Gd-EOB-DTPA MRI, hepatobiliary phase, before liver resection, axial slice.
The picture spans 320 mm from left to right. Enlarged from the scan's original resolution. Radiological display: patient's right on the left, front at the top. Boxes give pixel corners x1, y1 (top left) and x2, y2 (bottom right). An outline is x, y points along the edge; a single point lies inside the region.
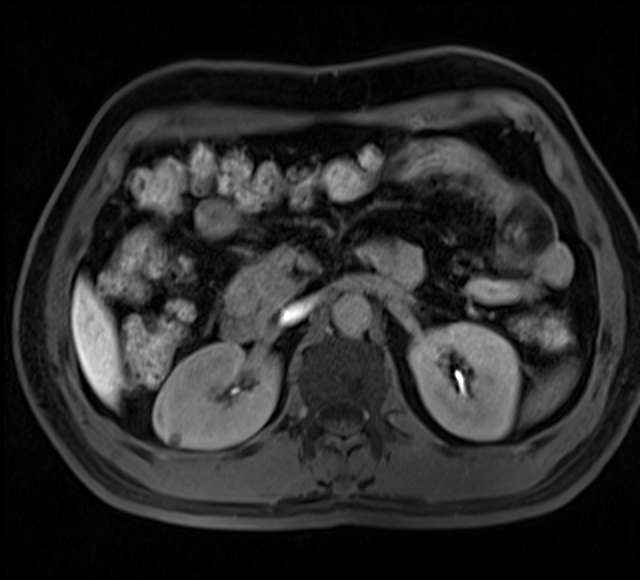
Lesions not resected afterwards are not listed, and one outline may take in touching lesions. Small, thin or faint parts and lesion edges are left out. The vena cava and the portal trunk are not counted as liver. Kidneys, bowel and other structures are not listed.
Anatomy and findings:
- Liver: x1=72 y1=282 x2=117 y2=401
- Spleen: outline 568,360 577,362 577,373 563,401 545,415 533,421 526,421 524,419 526,400 537,394 540,386
- Right paraspinal muscle group: x1=152 y1=442 x2=339 y2=501
- Left paraspinal muscle group: x1=350 y1=442 x2=537 y2=501
No resected lesion lies on this slice.